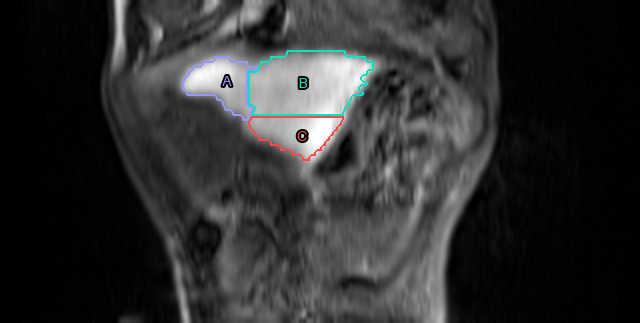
Gd-EOB-DTPA MRI, hepatobiliary phase, before liver resection, coronal reconstruction from the axial series, with regions outlined and lettered.
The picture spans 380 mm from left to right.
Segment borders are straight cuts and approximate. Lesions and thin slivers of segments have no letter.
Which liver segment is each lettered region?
A: Couinaud segment IV
B: Couinaud segment II
C: Couinaud segment III